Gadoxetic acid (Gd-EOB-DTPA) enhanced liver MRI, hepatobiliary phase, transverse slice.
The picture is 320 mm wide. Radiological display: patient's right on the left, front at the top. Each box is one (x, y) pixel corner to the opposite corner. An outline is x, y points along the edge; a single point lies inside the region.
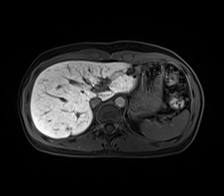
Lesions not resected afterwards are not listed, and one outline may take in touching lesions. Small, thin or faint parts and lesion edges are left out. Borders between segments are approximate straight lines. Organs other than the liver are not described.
Segment 1 lies at outline 106,90 110,90 114,93 112,96 111,96 109,98 108,98 105,100 102,100 98,96 94,96 93,95 94,93 98,93 99,92 105,91. Segment 3 lies at outline 111,62 127,62 133,68 135,66 139,68 136,83 131,90 127,92 114,92 110,89 110,79 105,77 105,63. Segment 4 occupies outline 71,61 90,61 104,63 104,77 101,76 96,83 92,84 89,80 81,74. Segment 7 is seen at outline 32,95 88,102 91,111 91,120 89,124 79,133 71,134 65,137 53,137 47,135 40,131 33,121 31,114. Segment 8 occupies outline 68,61 70,61 74,67 80,73 83,77 84,82 89,86 90,90 93,93 93,96 91,97 88,101 32,94 36,79 45,69 55,64. Liver lesion: outline 67,126 68,127 71,127 72,128 72,129 71,130 69,130 68,131 67,131 65,129 65,128, lying in segment 7, 12 mm across on this slice, hypointense relative to the liver.